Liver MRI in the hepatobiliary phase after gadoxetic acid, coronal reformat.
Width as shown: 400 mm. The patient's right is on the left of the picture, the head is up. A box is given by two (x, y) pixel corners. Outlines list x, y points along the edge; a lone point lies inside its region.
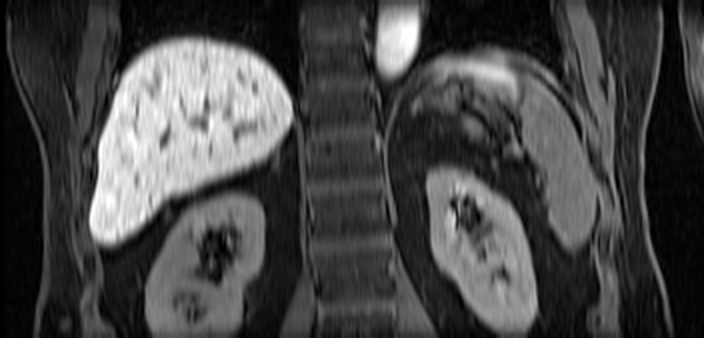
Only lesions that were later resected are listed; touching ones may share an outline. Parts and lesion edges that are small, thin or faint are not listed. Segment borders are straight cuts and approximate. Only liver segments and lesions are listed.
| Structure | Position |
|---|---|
| segment VI | outline (109, 116) (290, 116) (291, 120) (277, 151) (262, 163) (229, 173) (226, 179) (214, 179) (191, 194) (165, 200) (132, 237) (105, 247) (95, 242) (88, 230) (88, 207) (98, 172) (98, 138) |
| segment VII | outline (169, 37) (216, 37) (219, 42) (238, 42) (249, 53) (256, 53) (265, 63) (270, 63) (273, 72) (283, 80) (293, 107) (292, 116) (110, 115) (112, 96) (122, 70) (141, 53) (146, 53) (153, 42) (166, 42) |
No lesion that was later resected is cut by this slice.